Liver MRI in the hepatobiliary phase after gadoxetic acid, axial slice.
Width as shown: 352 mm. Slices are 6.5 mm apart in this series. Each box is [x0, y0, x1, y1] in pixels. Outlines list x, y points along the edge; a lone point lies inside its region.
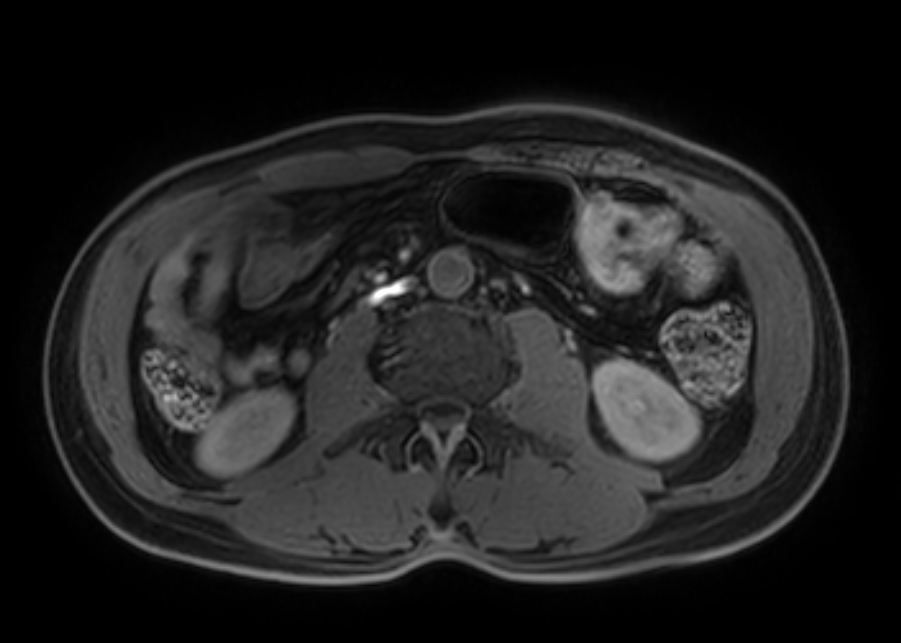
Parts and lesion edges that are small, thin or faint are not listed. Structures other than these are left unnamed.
The right paraspinal muscle group lies at outline 357,453 366,457 365,462 388,465 398,476 424,471 437,484 426,520 408,536 409,547 358,547 342,532 339,538 349,551 308,552 256,538 236,517 244,498 324,480. The left paraspinal muscle group lies at outline 525,456 555,470 640,492 649,505 647,521 623,540 579,552 551,551 576,541 574,536 539,537 531,546 482,541 460,514 462,483 478,474 501,476 508,461.